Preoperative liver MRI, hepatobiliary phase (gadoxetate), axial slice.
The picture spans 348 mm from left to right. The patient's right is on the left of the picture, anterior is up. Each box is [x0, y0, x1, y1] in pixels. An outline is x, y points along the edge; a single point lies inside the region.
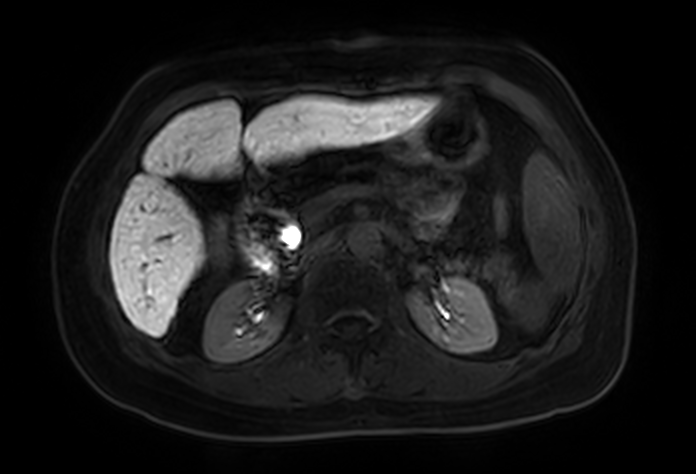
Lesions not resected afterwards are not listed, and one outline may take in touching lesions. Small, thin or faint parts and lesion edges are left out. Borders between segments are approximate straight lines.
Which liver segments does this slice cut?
Couinaud segments III, IV, V and VI.
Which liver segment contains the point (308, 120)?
Couinaud segment III.
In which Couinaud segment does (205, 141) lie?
Couinaud segment IV.